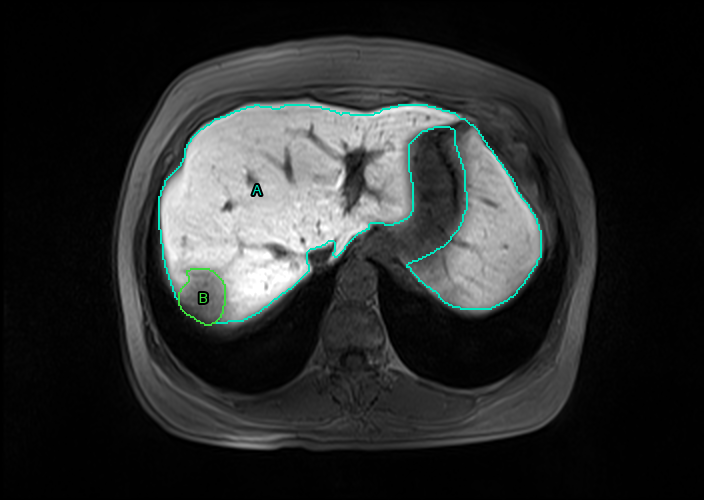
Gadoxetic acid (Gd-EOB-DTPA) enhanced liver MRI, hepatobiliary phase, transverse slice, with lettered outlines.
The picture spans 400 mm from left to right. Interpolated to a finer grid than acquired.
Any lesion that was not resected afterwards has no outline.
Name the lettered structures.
A: liver
B: liver lesion (later resected)